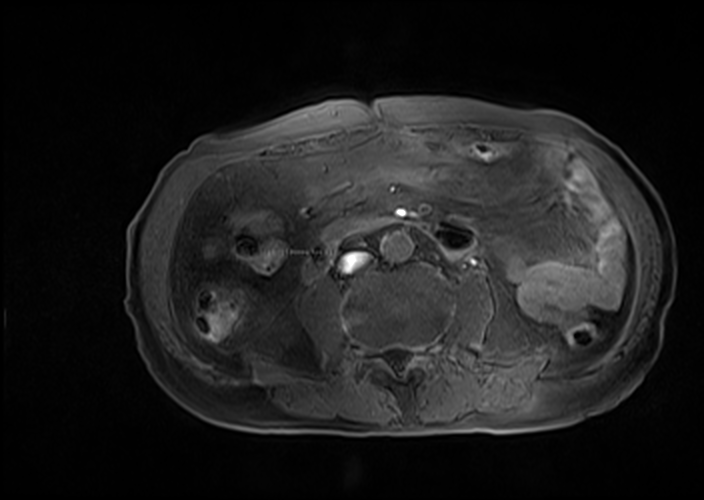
Gd-EOB-DTPA MRI, hepatobiliary phase, before liver resection, transverse slice.
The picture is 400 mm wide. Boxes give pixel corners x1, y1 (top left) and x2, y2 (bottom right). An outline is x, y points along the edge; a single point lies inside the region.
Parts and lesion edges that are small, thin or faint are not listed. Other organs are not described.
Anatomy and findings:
- Right back muscle group (paraspinal): x1=272 y1=382 x2=385 y2=421
- Left back muscle group (paraspinal): (458, 393)